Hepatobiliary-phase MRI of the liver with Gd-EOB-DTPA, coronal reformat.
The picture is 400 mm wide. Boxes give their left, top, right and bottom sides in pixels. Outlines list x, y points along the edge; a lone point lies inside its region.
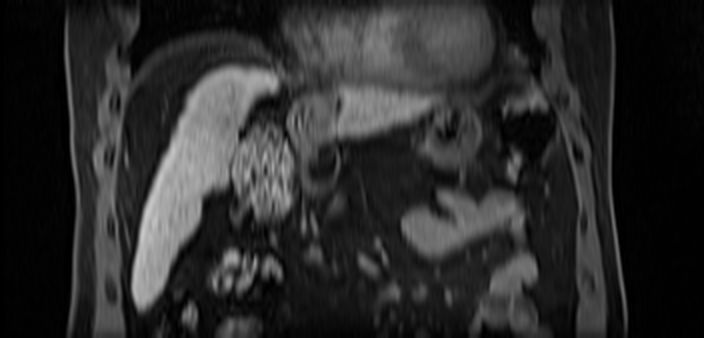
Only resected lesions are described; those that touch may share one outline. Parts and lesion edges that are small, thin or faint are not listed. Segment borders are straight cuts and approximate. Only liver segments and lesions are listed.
Segment II: outline (347, 90) (416, 90) (419, 95) (440, 95) (441, 98) (435, 99) (422, 115) (342, 115). Segment III lies at outline (342, 116) (414, 116) (415, 120) (391, 120) (388, 126) (379, 126) (366, 136) (335, 136) (330, 128) (335, 121) (341, 121). Segment IV is seen at outline (241, 100) (252, 100) (253, 104) (241, 107) (241, 125) (233, 128) (237, 133) (237, 141) (234, 147) (184, 146) (182, 138) (178, 136) (179, 132) (196, 132) (201, 116) (224, 116) (227, 111) (238, 111) and outline (256, 69) (259, 74) (268, 74) (271, 79) (276, 79) (277, 83) (265, 83) (263, 85) (263, 88) (262, 89) (257, 89) (254, 94) (245, 94) (242, 88) (242, 85) (246, 83) (248, 75) (249, 74) (254, 74) (256, 72). Segment V lies at outline (171, 137) (180, 137) (185, 148) (233, 148) (233, 162) (229, 165) (229, 183) (225, 188) (209, 189) (201, 196) (201, 220) (171, 260) (165, 289) (146, 311) (139, 311) (130, 281) (134, 278) (140, 217) (144, 215). Segment VIII: outline (221, 63) (255, 69) (241, 85) (251, 99) (241, 99) (238, 110) (227, 110) (224, 115) (201, 115) (196, 131) (179, 131) (172, 136) (186, 96) (199, 79) (216, 74).
No lesion that was later resected is cut by this slice.